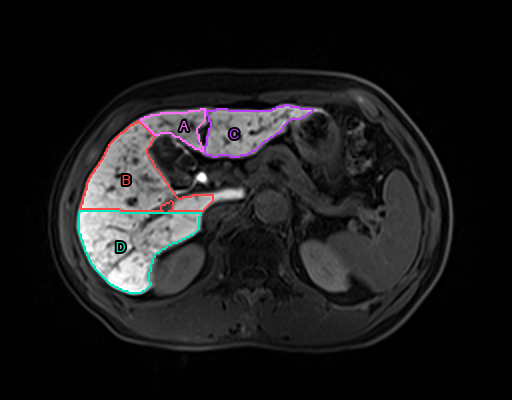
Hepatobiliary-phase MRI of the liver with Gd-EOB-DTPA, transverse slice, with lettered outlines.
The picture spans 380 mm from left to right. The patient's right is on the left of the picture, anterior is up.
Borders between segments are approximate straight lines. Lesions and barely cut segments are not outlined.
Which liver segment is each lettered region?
A: segment IV
B: segment V
C: segment III
D: segment VI